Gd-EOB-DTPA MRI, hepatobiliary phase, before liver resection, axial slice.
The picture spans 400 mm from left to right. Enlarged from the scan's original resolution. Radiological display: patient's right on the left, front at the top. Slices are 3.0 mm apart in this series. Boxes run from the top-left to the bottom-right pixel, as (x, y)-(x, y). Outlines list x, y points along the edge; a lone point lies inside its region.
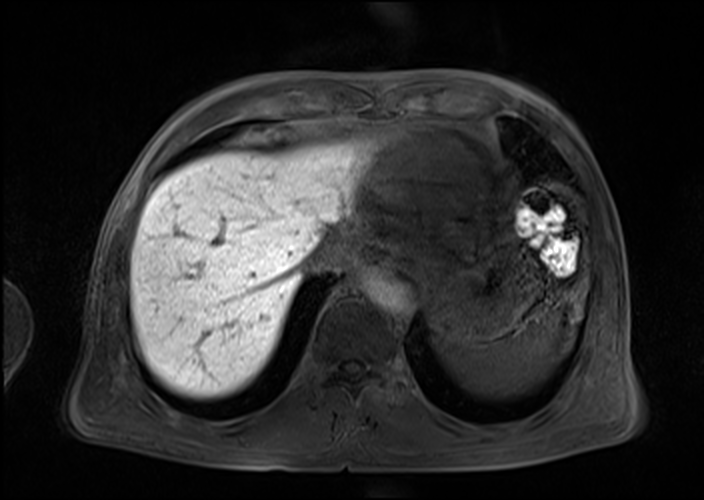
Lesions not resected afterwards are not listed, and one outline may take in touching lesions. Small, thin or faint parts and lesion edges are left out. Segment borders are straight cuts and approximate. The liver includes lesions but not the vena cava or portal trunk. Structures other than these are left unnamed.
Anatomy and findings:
- Liver: outline (400, 128) (429, 130) (463, 148) (477, 164) (469, 205) (453, 212) (445, 237) (417, 249) (384, 249) (362, 243) (337, 219) (322, 225) (315, 247) (295, 266) (301, 277) (275, 345) (259, 369) (221, 395) (186, 395) (166, 385) (138, 349) (128, 307) (138, 218) (166, 174) (230, 150) (281, 156)
- Spleen: outline (550, 318) (557, 322) (557, 329) (551, 336) (549, 353) (545, 354) (541, 369) (525, 383) (506, 385) (505, 389) (480, 385) (462, 373) (450, 359) (450, 354) (471, 350) (472, 346) (509, 342) (510, 338) (517, 338)
- Hepatic lesion: outline (412, 134) (425, 134) (457, 144) (471, 154) (477, 164) (477, 181) (471, 188) (469, 205) (449, 212) (445, 237) (431, 245) (384, 243) (368, 231) (364, 218) (354, 209) (352, 192) (356, 178) (382, 140) (405, 140); located in Couinaud segment II; longest diameter 75 mm here; hypointense relative to the liver